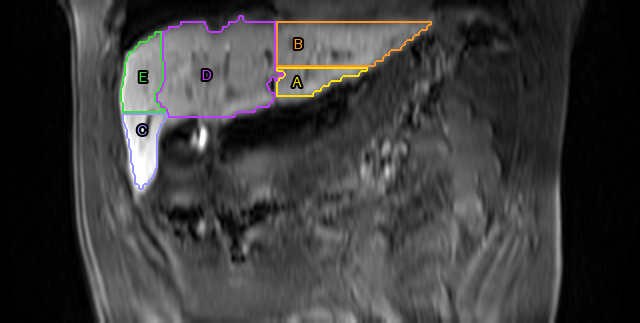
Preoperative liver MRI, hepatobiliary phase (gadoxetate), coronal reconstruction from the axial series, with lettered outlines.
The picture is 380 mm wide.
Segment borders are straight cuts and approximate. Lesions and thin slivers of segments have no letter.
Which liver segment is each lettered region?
A: segment III
B: segment II
C: segment V
D: segment IV
E: segment VIII